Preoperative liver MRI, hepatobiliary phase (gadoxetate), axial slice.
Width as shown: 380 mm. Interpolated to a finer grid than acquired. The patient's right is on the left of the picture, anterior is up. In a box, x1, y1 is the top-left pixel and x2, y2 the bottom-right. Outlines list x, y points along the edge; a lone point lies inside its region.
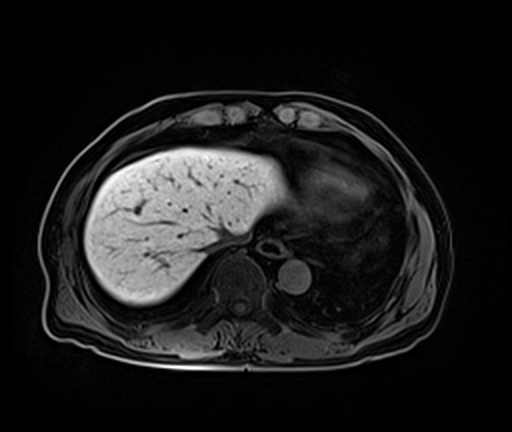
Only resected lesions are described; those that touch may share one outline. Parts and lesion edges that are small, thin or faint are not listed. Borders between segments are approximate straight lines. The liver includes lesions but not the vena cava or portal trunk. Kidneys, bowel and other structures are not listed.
The liver occupies outline 176,148 233,150 269,158 275,162 281,174 287,190 287,199 260,213 245,231 236,233 220,227 215,232 215,239 201,248 203,259 169,295 151,303 130,303 118,299 100,283 86,255 84,232 92,204 102,184 112,174 142,158.